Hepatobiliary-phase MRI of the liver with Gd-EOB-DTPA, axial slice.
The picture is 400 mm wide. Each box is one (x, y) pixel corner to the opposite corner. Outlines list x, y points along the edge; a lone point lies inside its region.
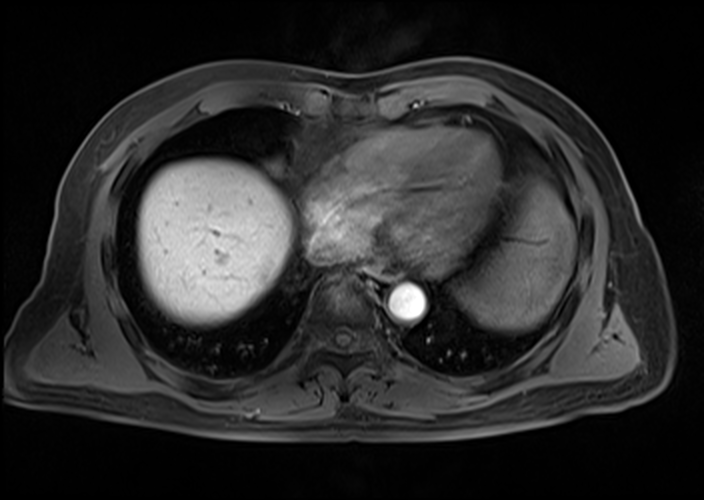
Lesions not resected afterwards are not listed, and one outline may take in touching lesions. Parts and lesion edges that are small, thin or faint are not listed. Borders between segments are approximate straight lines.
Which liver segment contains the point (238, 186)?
Segment IV.
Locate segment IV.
Outline 190,160 225,160 257,172 287,208 291,218 291,243 282,245 267,231 174,169 176,164.
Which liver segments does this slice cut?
Segments IV, VII and VIII.
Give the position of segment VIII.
Outline 172,166 285,246 285,259 277,275 207,287 157,291 148,287 140,265 140,212 150,184.
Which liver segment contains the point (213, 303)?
Segment VII.